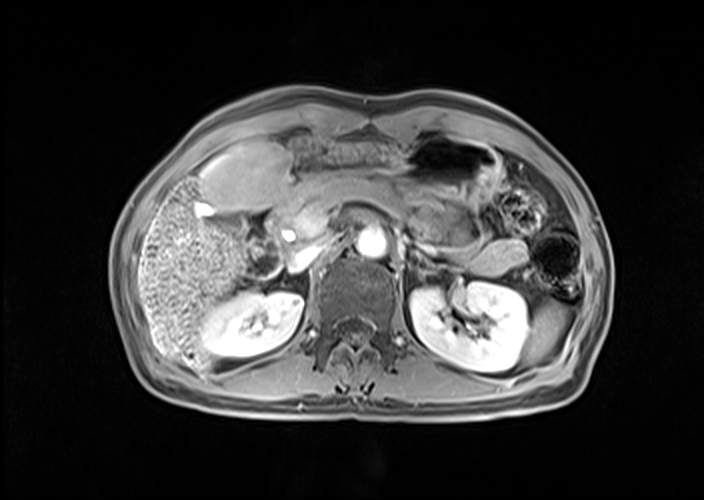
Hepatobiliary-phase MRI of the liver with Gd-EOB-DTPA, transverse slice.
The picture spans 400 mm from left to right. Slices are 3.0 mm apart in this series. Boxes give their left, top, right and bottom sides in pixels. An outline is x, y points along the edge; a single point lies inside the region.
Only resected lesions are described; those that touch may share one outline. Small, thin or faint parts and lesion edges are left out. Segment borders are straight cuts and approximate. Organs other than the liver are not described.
Segment III lies at left=286, top=134, right=403, bottom=171. Segment IV occupies left=198, top=138, right=291, bottom=211. Segment V: outline (186, 178) (199, 180) (201, 191) (197, 192) (193, 202) (195, 217) (210, 230) (235, 240) (241, 248) (237, 265) (223, 289) (138, 285) (138, 268) (148, 228) (170, 190). Segment VI occupies left=138, top=286, right=221, bottom=365. The lesion lies at left=198, top=140, right=291, bottom=211, in segment IV, measuring 57 mm on this slice.